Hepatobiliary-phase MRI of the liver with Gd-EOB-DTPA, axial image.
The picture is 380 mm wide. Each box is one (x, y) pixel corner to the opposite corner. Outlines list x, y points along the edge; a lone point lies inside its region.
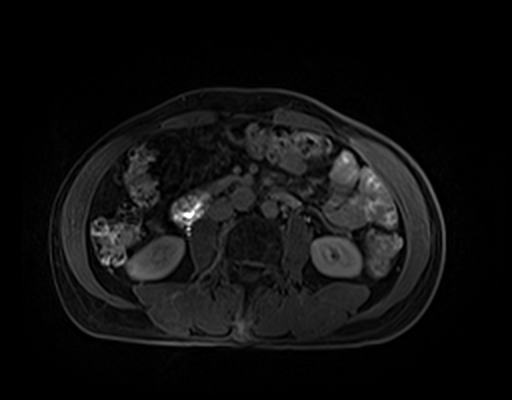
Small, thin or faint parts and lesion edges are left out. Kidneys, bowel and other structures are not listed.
The right paraspinal muscle group lies at outline 188,286 205,288 212,300 222,286 237,286 241,290 241,307 229,316 225,333 210,333 199,327 190,329 187,335 172,333 158,327 148,317 148,308 152,304. Left paraspinal muscle group: outline 292,288 300,292 311,290 320,298 347,312 345,325 311,339 296,339 291,331 285,335 256,335 252,331 258,323 256,302 266,292 277,290 277,301 281,306.